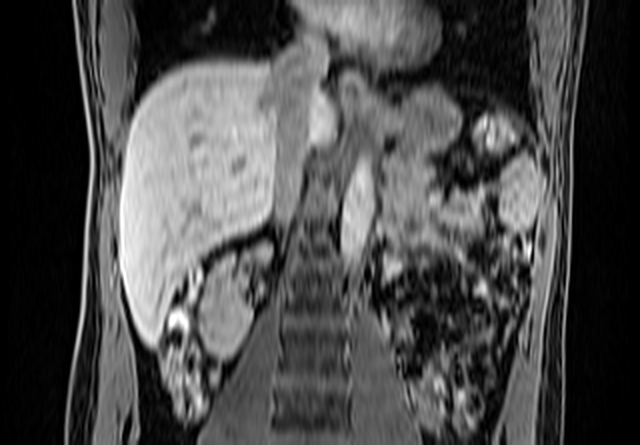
Gd-EOB-DTPA MRI, hepatobiliary phase, before liver resection, coronal reconstruction from the axial series.
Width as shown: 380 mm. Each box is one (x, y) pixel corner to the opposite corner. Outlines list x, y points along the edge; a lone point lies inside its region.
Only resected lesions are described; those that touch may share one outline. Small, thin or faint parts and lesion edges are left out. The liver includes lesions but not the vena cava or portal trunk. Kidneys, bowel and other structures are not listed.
{"liver": "box (118, 56) to (279, 343) and point (323, 123)", "spleen": "(500, 157) to (537, 227)"}
No lesion that was later resected is cut by this slice.